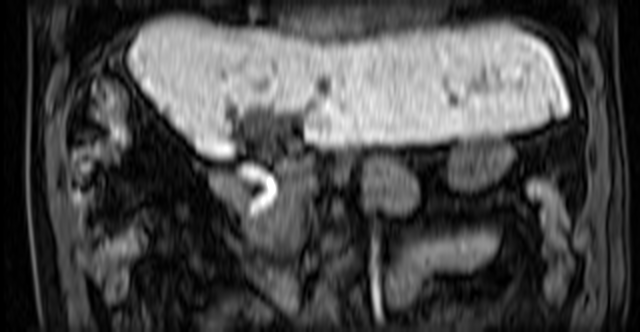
Hepatobiliary-phase MRI of the liver with Gd-EOB-DTPA, coronal reformatted image.
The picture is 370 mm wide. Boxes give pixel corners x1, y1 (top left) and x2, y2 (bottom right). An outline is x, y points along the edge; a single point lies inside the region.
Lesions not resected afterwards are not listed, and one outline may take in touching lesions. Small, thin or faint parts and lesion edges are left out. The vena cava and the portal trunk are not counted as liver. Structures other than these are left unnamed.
On this slice:
- Liver: outline 177,10 235,31 274,31 324,46 374,42 391,31 460,31 479,21 510,21 547,48 567,107 564,113 549,108 546,118 520,129 402,144 311,144 302,113 247,108 229,120 229,154 213,155 178,128 132,66 146,22